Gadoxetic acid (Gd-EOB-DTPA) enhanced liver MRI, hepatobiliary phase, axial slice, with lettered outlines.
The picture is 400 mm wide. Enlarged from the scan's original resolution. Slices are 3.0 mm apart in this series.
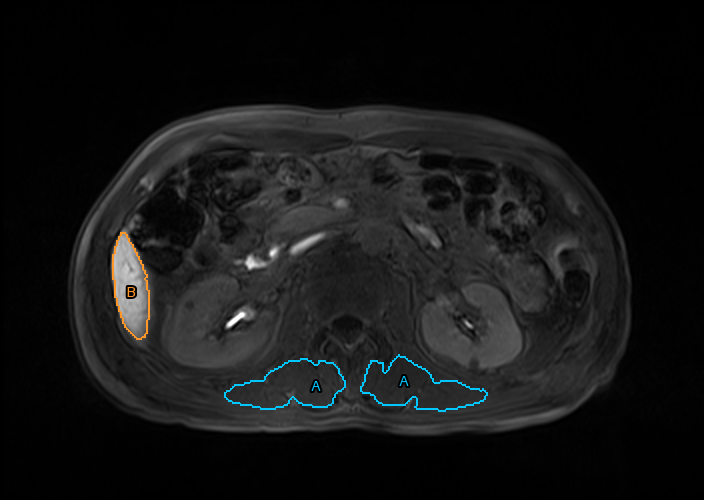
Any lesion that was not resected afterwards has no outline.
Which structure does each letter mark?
A: paraspinal muscle group (erector spinae)
B: liver